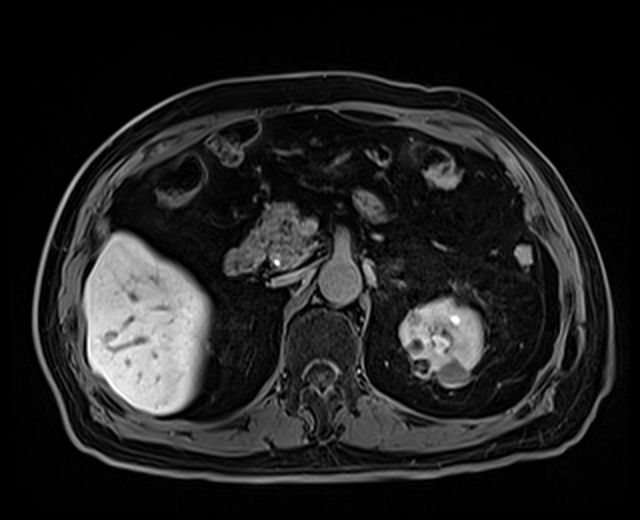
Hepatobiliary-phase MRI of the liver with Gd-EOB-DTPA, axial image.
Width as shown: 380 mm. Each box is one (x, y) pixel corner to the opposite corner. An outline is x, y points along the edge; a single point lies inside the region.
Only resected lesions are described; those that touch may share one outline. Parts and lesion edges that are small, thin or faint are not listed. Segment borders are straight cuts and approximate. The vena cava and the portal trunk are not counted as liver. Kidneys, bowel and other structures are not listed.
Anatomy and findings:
- Liver: outline 118,230 141,238 162,258 189,272 211,304 211,333 199,389 185,405 171,413 152,413 128,403 90,369 84,284 92,275 104,246
- Right paraspinal muscle group (erector spinae): outline 270,400 283,402 286,416 301,416 304,412 313,414 311,433 308,435 305,423 299,428 307,445 216,449 204,447 194,437 196,432 228,430 247,434 254,416
- Left paraspinal muscle group (erector spinae): outline 360,398 375,398 393,410 406,426 453,424 461,428 461,435 453,441 421,449 356,447 340,439 344,426 340,423 339,427 332,427 332,422 334,414 342,408 357,416
This slice passes through no resected lesion.